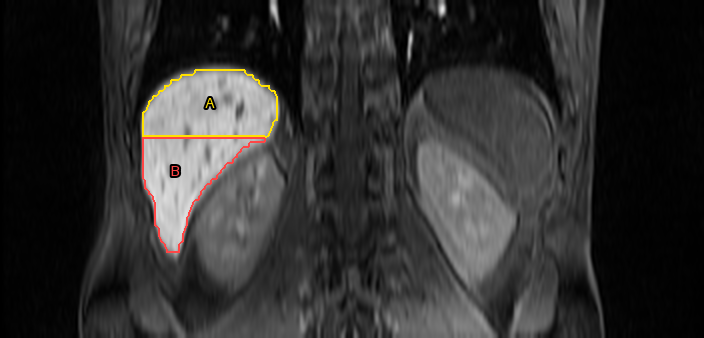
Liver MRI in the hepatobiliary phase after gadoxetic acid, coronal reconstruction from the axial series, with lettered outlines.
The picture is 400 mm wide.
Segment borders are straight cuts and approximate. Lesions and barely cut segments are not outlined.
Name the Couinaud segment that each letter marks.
A: segment VII (right posterior section, superior)
B: segment VI (right posterior section, inferior)